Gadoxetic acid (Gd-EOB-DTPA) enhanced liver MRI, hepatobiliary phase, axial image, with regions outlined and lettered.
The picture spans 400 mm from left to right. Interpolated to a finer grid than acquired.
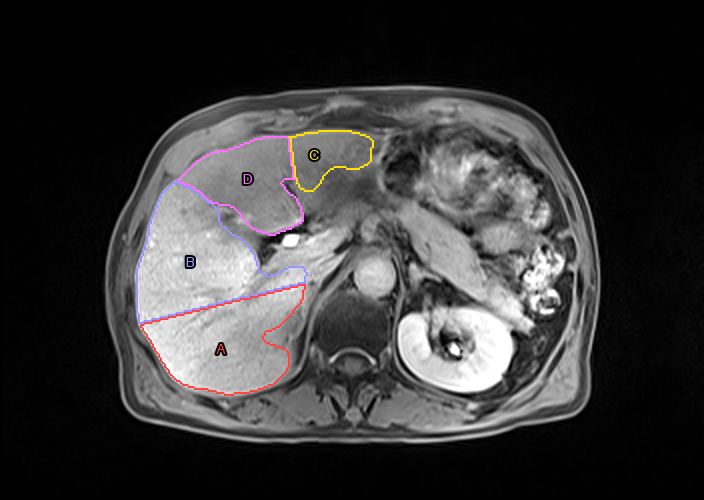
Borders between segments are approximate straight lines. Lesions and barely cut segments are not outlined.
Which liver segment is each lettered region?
A: S6
B: S5
C: S3
D: S4